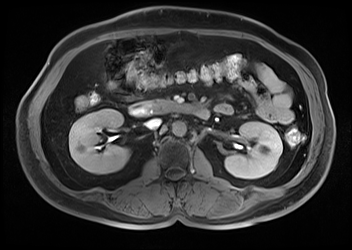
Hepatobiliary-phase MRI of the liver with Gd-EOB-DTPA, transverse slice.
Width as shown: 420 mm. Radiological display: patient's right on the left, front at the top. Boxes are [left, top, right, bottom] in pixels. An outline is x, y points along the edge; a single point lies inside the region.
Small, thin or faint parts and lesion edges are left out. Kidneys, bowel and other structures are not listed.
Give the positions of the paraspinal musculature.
Right paraspinal musculature: outline 154,185 158,185 161,188 169,186 173,191 173,194 168,202 168,212 166,214 137,217 127,214 115,207 113,201 116,196 133,189. The left paraspinal musculature lies at outline 196,183 202,183 221,193 228,191 239,195 243,199 242,207 231,214 219,217 208,217 205,215 188,213 186,203 179,193 184,185 192,187.